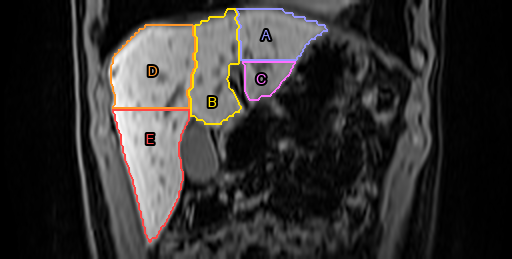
Gd-EOB-DTPA MRI, hepatobiliary phase, before liver resection, coronal reformatted image, with regions outlined and lettered.
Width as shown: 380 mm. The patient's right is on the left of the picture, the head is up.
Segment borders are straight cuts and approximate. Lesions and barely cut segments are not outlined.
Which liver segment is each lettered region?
A: segment II
B: segment IV
C: segment III
D: segment VIII
E: segment V